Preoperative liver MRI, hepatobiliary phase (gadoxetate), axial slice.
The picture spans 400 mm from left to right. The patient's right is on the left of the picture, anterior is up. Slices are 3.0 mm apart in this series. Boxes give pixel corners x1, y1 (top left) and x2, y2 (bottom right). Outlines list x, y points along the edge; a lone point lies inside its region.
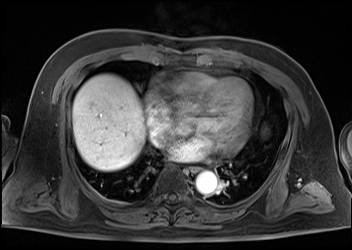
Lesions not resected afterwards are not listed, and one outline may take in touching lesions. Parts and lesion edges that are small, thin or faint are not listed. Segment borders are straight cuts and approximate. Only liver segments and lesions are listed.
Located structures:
- Segment 4: (110, 87)
- Segment 7: (117, 161)
- Segment 8: (100, 127)
No lesion that was later resected is cut by this slice.